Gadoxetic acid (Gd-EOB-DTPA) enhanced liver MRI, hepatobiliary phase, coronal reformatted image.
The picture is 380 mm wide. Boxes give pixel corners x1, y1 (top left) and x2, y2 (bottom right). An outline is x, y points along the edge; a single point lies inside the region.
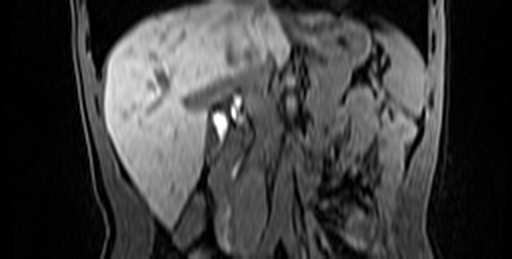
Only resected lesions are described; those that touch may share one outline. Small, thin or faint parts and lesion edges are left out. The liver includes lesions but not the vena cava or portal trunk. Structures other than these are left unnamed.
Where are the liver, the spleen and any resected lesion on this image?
Liver: outline 212,0 228,4 236,24 248,13 261,16 272,12 289,51 282,60 266,52 260,64 181,98 186,109 205,110 203,160 193,189 173,225 167,226 130,176 106,124 108,61 118,41 147,16. The spleen occupies outline 390,25 415,45 425,61 423,71 427,79 421,91 427,95 423,98 421,112 400,108 398,98 384,83 392,61 382,51 374,33 377,28 389,28.
No resected lesion lies on this slice.